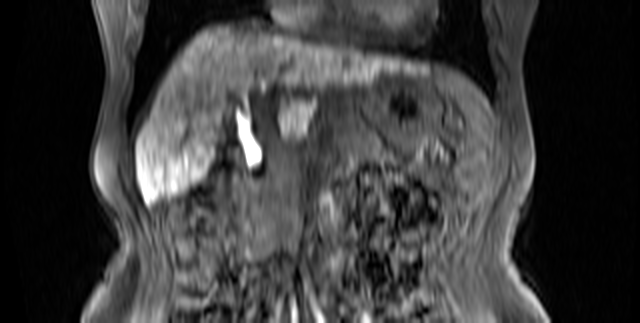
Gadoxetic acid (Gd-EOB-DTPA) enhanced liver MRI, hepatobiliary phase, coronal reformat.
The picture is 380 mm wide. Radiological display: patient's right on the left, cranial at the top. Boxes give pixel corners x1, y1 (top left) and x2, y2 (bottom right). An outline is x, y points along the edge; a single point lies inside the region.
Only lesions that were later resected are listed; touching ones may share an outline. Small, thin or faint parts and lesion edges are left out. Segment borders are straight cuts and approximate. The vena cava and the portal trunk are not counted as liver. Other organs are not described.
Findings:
- Liver: outline 213,25 255,35 292,35 310,45 362,50 365,56 393,56 395,61 415,61 429,74 247,90 213,127 213,160 203,175 172,196 147,201 136,175 136,142 170,66 201,30 and outline 279,96 310,96 315,102 304,135 282,134 278,124
- Spleen: outline 477,151 482,151 485,157 485,160 479,162 481,167 481,175 479,177 481,185 478,191 461,191 460,183 456,180 456,177 458,172 464,170 462,157 475,156